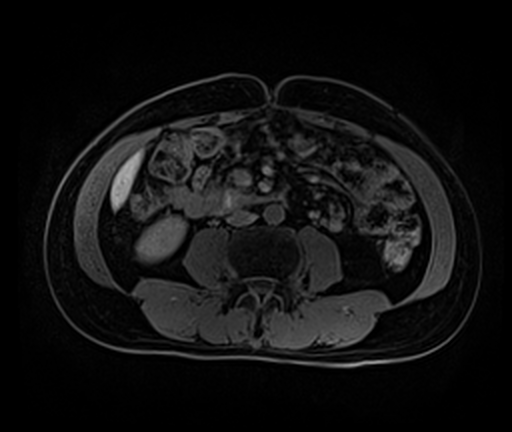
Preoperative liver MRI, hepatobiliary phase (gadoxetate), axial image.
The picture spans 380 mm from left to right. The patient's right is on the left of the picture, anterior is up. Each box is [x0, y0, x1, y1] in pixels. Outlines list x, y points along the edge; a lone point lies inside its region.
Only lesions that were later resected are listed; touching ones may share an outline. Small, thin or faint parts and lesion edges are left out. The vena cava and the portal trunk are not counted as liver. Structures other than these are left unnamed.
On this slice:
- Liver: outline 136,154 139,154 139,163 137,164 137,169 135,170 133,177 131,178 129,189 127,190 123,201 117,207 114,207 114,204 112,203 112,186 114,185 114,180 116,179 118,172 124,167 124,164
- Right paraspinal musculature: outline 152,300 217,300 222,316 241,308 247,314 247,337 241,341 212,343 196,331 193,341 168,339 158,333 142,311 142,304
- Left paraspinal musculature: outline 308,302 342,312 365,312 375,322 373,329 361,341 345,347 326,347 325,341 312,341 309,345 301,347 272,347 264,337 264,326 270,321 274,310 289,314
No resected lesion lies on this slice.